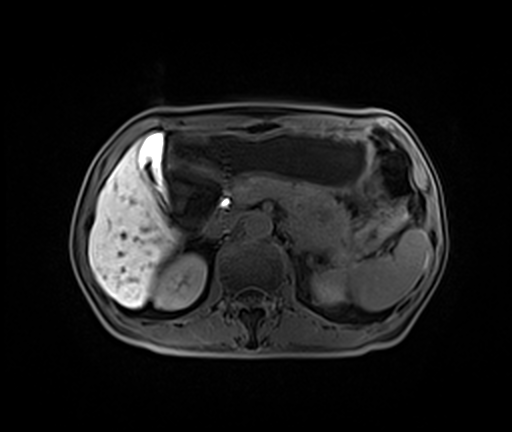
Preoperative liver MRI, hepatobiliary phase (gadoxetate), transverse slice.
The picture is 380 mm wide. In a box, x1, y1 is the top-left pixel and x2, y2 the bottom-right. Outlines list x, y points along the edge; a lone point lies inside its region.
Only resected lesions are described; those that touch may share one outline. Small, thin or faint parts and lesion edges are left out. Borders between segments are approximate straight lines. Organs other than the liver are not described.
Segment V occupies outline 130,146 137,148 137,163 141,168 143,181 165,212 167,235 88,251 88,240 94,225 96,198 104,191 112,170. Segment VI: outline 166,236 169,239 147,270 147,297 141,307 126,309 111,295 102,291 94,275 88,252.
No resected lesion lies on this slice.